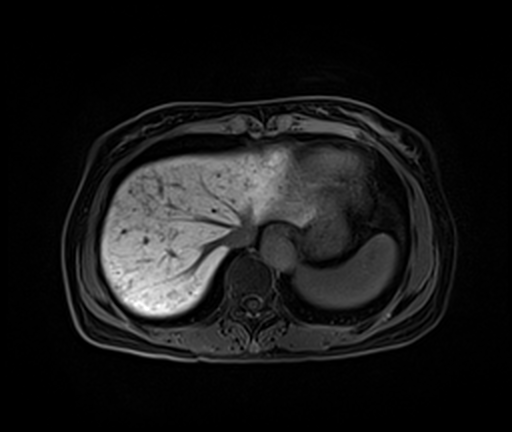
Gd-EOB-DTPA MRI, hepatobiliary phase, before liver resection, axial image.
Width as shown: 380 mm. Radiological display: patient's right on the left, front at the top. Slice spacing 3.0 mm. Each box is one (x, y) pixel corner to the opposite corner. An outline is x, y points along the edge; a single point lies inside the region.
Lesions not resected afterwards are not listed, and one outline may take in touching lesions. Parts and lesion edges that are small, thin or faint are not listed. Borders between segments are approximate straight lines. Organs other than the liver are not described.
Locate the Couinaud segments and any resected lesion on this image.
Segment II (left lateral section, superior) occupies outline 276,148 287,152 289,187 313,196 313,215 303,223 294,223 285,217 266,217 261,221 242,217 241,221 234,225 206,156 263,154. Segment IV (left medial section) is seen at outline 180,156 207,158 233,222 233,225 227,226 229,229 120,187 138,168. Segment VII (right posterior section, superior) is seen at outline 204,246 223,246 225,255 215,266 197,301 177,313 146,315 132,309 116,295 106,275 108,268. Segment VIII (right anterior section, superior): outline 118,188 125,188 229,231 217,241 203,247 166,253 159,257 104,269 102,236.
No lesion that was later resected is cut by this slice.